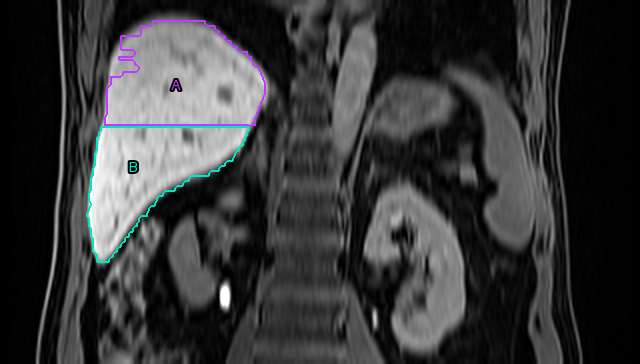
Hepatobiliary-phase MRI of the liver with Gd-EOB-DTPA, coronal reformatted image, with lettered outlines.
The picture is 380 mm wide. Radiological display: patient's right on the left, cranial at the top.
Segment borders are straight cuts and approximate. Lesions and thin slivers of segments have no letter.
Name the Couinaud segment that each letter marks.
A: segment VII (right posterior section, superior)
B: segment VI (right posterior section, inferior)